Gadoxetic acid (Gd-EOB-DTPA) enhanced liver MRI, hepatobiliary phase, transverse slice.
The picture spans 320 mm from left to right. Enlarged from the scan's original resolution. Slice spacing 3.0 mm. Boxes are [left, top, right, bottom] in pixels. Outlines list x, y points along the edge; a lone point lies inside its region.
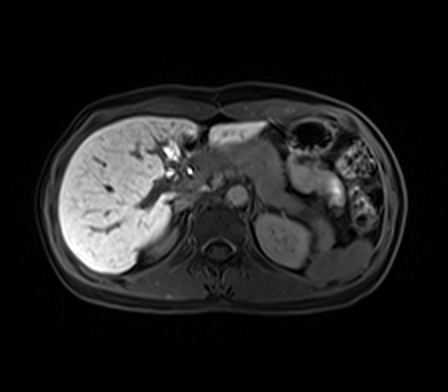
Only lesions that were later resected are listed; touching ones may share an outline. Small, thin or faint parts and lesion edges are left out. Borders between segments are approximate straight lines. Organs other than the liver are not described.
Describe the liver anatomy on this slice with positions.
Couinaud segment III is seen at (223, 134). Couinaud segment IV lies at (161, 127). Couinaud segment V: (120, 157). Couinaud segment VI is seen at (106, 229).